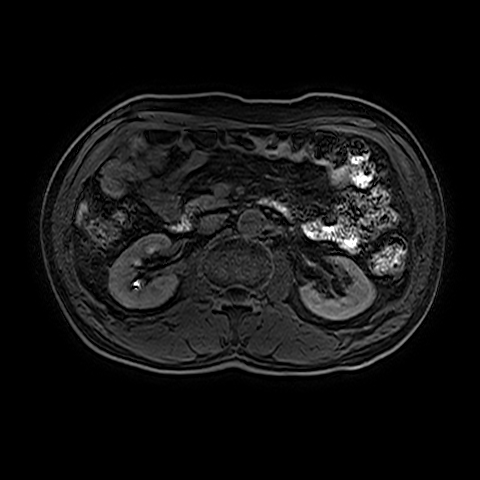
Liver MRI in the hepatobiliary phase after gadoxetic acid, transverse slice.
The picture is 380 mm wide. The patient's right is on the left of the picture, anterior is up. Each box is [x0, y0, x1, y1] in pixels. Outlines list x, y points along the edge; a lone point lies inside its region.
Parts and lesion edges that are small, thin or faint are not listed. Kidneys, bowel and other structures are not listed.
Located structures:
- Right paraspinal muscle group (erector spinae): outline 188,306 226,316 228,335 219,349 212,352 202,351 192,359 183,360 176,356 151,353 128,338 129,334 138,327 152,326 180,307
- Left paraspinal muscle group (erector spinae): outline 266,313 287,317 300,326 339,340 339,347 326,359 306,363 280,360 251,352 248,341 253,337 244,336 242,321 248,317